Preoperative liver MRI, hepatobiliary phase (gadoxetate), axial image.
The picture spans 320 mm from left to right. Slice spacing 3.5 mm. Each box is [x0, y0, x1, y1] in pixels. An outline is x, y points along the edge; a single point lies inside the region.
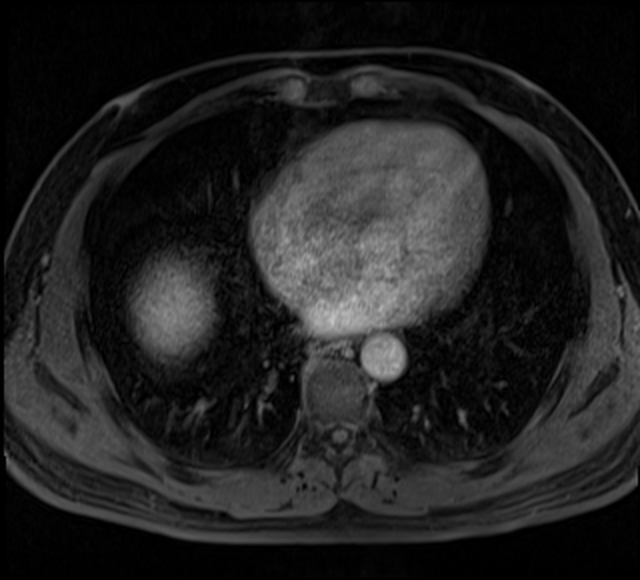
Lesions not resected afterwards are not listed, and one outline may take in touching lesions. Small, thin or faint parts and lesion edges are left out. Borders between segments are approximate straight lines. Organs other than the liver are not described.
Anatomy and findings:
- S8: outline 168,272 183,276 203,304 199,327 175,345 154,341 144,329 140,311 144,292 158,276
This slice passes through no resected lesion.